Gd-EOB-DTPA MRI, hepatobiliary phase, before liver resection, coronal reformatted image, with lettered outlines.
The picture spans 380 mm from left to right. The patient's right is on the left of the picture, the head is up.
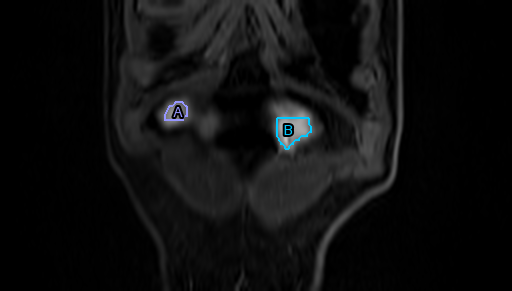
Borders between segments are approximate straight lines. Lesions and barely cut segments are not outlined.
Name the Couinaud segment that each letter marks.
A: segment IV
B: segment III